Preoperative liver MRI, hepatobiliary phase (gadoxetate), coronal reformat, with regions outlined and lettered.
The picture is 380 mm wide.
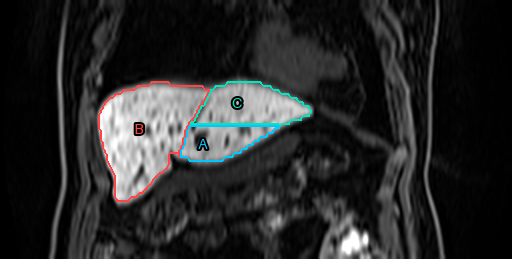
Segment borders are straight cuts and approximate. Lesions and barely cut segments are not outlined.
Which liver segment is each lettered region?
A: S3
B: S4
C: S2